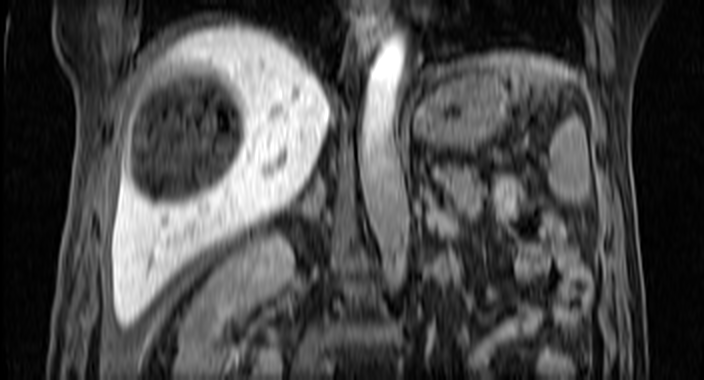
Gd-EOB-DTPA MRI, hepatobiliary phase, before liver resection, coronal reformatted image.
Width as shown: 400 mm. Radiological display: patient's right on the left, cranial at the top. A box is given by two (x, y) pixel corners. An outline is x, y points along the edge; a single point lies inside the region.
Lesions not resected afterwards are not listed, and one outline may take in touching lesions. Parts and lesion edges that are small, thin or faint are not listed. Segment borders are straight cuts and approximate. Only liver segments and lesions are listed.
{"segment VI": "outline (124, 153) (315, 156) (307, 178) (290, 200) (186, 258) (138, 316) (121, 321) (114, 304) (112, 238)", "segment VII": "outline (195, 26) (260, 26) (275, 42) (283, 43) (325, 91) (327, 120) (316, 152) (124, 152) (126, 128) (140, 93) (138, 85) (144, 83) (147, 74) (154, 72) (152, 64) (170, 43) (176, 42) (185, 32) (192, 32)", "focal liver lesion": "outline (189, 58) (222, 63) (223, 72) (233, 75) (245, 112) (245, 151) (233, 172) (196, 200) (145, 205) (138, 191) (128, 188) (132, 175) (126, 167) (130, 122) (142, 93) (138, 85); in segment VII with extension into segment VI; 92 mm across on this slice; hypointense relative to the liver"}